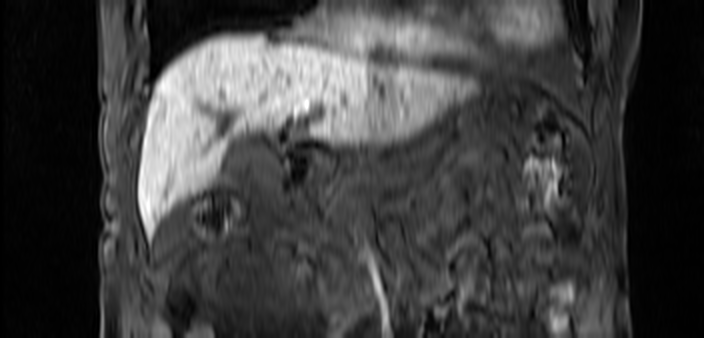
Preoperative liver MRI, hepatobiliary phase (gadoxetate), coronal reconstruction from the axial series.
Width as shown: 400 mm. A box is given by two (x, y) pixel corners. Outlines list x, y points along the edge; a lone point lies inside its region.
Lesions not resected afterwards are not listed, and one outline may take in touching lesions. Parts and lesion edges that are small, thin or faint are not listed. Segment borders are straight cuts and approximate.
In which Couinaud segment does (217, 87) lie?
Segment 8.
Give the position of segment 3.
Outline (315, 116) (432, 116) (433, 120) (412, 136) (405, 136) (402, 142) (358, 142) (356, 147) (345, 147) (343, 142) (321, 142) (318, 136) (310, 135).
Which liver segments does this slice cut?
Segments 2, 3, 4, 5 and 8.